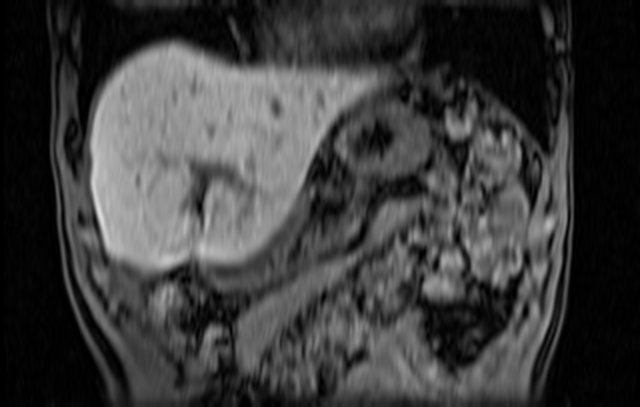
Hepatobiliary-phase MRI of the liver with Gd-EOB-DTPA, coronal reformat.
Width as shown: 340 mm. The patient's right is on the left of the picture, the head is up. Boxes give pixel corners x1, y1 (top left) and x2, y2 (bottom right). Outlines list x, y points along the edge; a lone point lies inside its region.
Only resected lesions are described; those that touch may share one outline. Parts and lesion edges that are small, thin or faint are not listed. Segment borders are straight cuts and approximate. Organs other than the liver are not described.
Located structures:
- Couinaud segment II: outline 240,68 344,68 346,73 363,73 366,68 368,73 396,73 397,83 371,89 350,106 343,106 317,142 316,152 229,152 238,117 238,103 232,100 230,91 238,83
- Couinaud segment III: outline 230,153 311,153 311,156 297,196 281,224 248,259 227,259 224,265 219,265 216,259 200,258 198,238 204,230 204,204 212,170
- Couinaud segment IV: outline 165,40 239,68 229,91 237,117 229,156 216,169 191,171 197,248 176,265 147,270 112,252 100,215 124,122 122,68
- Couinaud segment V: outline 111,169 113,171 111,190 107,193 101,213 99,214 94,202 94,193 92,190 92,170
- Couinaud segment VIII: outline 119,68 123,74 125,89 123,91 123,122 117,156 109,159 110,169 92,169 90,137 96,117 96,108 104,86 112,74 118,72
No lesion that was later resected is cut by this slice.